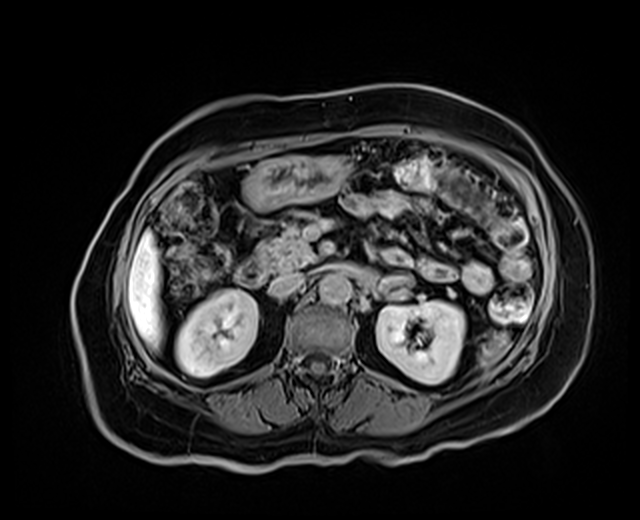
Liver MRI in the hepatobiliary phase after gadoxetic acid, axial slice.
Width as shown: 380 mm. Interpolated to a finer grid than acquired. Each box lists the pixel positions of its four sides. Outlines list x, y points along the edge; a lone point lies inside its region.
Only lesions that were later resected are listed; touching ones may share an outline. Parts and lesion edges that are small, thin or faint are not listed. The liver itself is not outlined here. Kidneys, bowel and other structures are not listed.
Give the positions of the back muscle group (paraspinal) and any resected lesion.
The right back muscle group (paraspinal) lies at outline (276, 380) (281, 382) (288, 400) (292, 399) (294, 390) (309, 390) (311, 394) (311, 405) (300, 411) (299, 417) (291, 423) (270, 423) (269, 429) (263, 433) (242, 433) (222, 425) (208, 405) (212, 394) (243, 394) (264, 382). The left back muscle group (paraspinal) lies at outline (354, 382) (379, 388) (396, 400) (421, 398) (429, 404) (427, 415) (417, 427) (391, 435) (362, 433) (355, 427) (336, 429) (330, 423) (332, 412) (326, 407) (324, 398) (330, 390) (339, 390) (349, 396).